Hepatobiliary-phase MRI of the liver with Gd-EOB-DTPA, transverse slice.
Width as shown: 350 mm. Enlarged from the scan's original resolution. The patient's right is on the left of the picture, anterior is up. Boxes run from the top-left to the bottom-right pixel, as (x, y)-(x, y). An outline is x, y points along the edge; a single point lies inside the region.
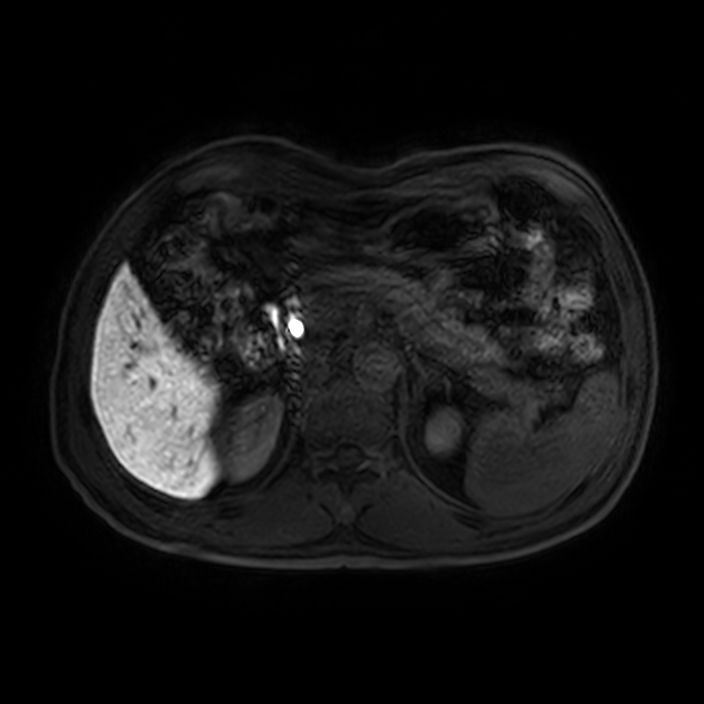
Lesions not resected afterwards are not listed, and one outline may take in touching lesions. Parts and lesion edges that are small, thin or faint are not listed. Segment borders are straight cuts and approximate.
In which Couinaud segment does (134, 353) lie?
Couinaud segment V.
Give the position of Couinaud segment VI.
Outline (200, 380) (213, 390) (205, 443) (215, 464) (215, 477) (201, 495) (180, 497) (142, 481) (116, 457) (94, 402).
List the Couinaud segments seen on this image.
Couinaud segments V and VI.
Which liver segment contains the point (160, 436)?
Couinaud segment VI.